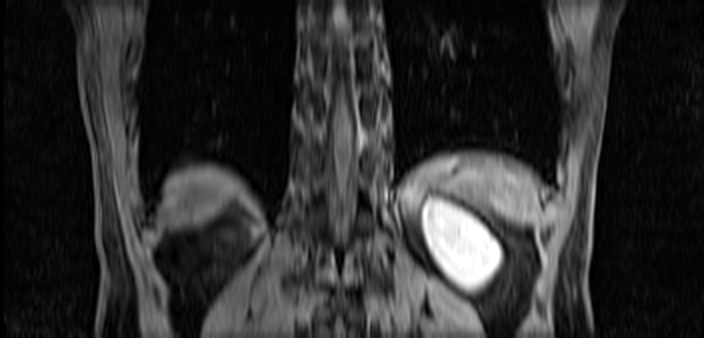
Preoperative liver MRI, hepatobiliary phase (gadoxetate), coronal reformat.
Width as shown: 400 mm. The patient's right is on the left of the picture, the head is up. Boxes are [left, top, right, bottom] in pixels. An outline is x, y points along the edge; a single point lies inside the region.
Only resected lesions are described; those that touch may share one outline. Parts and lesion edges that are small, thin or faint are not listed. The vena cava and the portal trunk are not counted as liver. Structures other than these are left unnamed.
On this slice:
- Liver: (197, 193)
- Spleen: outline 473,158 494,158 497,164 526,174 529,204 535,207 537,220 513,221 464,194 456,175